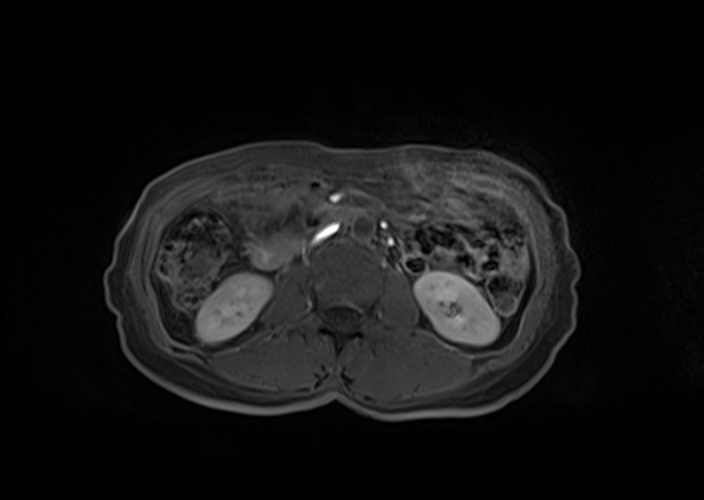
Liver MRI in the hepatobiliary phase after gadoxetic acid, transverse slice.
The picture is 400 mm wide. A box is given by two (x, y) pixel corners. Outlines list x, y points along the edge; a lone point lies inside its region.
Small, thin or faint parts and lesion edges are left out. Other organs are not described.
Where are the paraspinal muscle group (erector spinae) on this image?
The right paraspinal muscle group (erector spinae) lies at (214, 336)-(329, 389). The left paraspinal muscle group (erector spinae) lies at (386, 371).